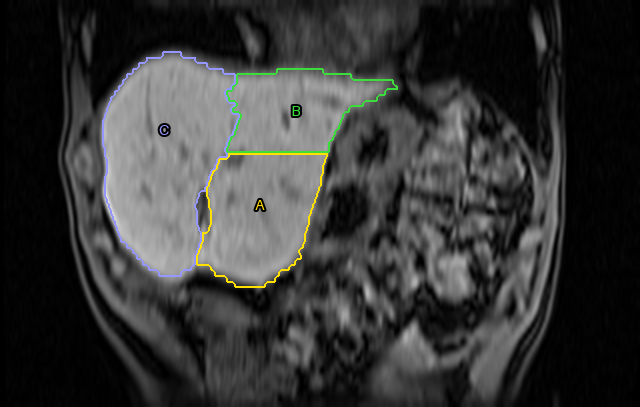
Gd-EOB-DTPA MRI, hepatobiliary phase, before liver resection, coronal reconstruction from the axial series, with regions outlined and lettered.
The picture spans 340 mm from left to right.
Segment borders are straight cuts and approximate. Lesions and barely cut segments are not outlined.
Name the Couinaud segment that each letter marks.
A: segment III
B: segment II
C: segment IV